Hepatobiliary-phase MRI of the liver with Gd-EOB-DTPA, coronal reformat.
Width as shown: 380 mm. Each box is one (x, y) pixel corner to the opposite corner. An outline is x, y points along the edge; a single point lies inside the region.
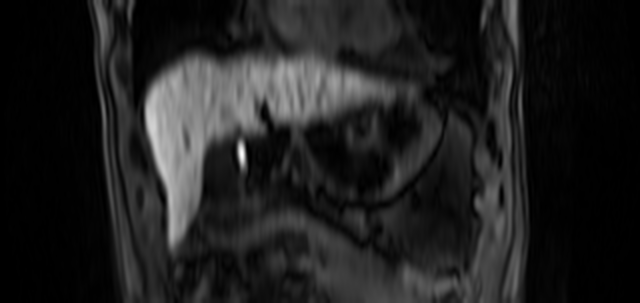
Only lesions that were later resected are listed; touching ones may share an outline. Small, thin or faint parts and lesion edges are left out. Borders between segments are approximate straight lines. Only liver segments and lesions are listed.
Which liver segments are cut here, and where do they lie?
S2 occupies (284, 56) to (397, 90). S3: (264, 91) to (393, 125). S4 is seen at outline 198,56 211,56 229,71 236,71 246,61 256,61 258,56 289,56 291,64 283,90 265,90 265,100 255,107 262,130 231,130 229,135 204,140 194,114. S5 occupies (146, 121) to (205, 241). S8 is seen at (146, 56) to (197, 120).
No lesion that was later resected is cut by this slice.